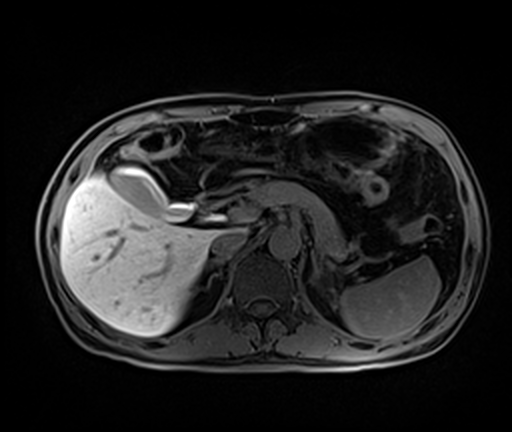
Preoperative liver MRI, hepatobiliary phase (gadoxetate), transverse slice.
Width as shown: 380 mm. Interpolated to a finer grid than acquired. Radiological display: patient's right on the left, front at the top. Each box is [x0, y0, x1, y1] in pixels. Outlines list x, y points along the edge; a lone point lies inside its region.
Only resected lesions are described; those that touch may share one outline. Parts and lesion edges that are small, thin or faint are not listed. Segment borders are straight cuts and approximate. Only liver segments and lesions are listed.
Segment V lies at outline 92,176 101,176 116,194 144,214 159,218 172,226 213,230 215,237 211,240 207,253 66,281 60,257 64,214 68,200 76,188. Segment VI is seen at outline 202,254 205,254 205,259 189,286 189,295 177,321 167,331 157,335 136,335 106,323 88,309 68,285 68,282 74,280 183,260.
This slice passes through no resected lesion.